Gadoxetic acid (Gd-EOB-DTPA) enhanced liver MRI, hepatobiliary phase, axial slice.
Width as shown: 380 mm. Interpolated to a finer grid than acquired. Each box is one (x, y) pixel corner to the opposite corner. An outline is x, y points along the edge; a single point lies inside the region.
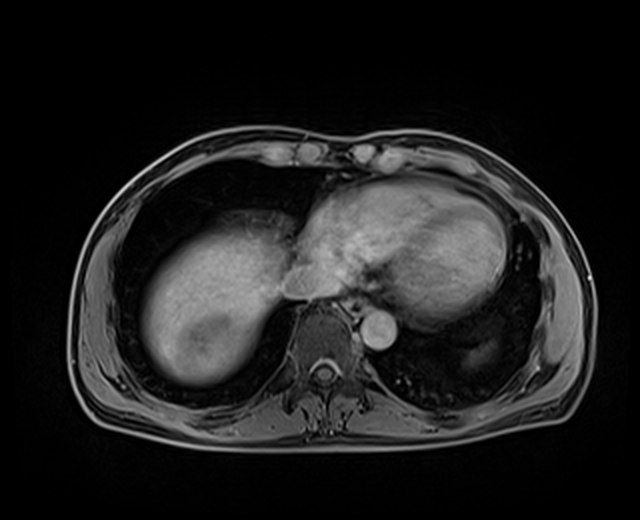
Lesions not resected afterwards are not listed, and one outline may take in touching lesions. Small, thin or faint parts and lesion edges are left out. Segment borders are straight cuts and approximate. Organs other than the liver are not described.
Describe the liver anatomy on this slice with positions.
Couinaud segment VII lies at (148, 278) to (263, 375). Couinaud segment VIII is seen at (172, 244) to (263, 281). Focal liver lesion: (174, 310) to (239, 373), lying in Couinaud segment VII, measuring 45 mm on this slice, hypointense relative to the liver.